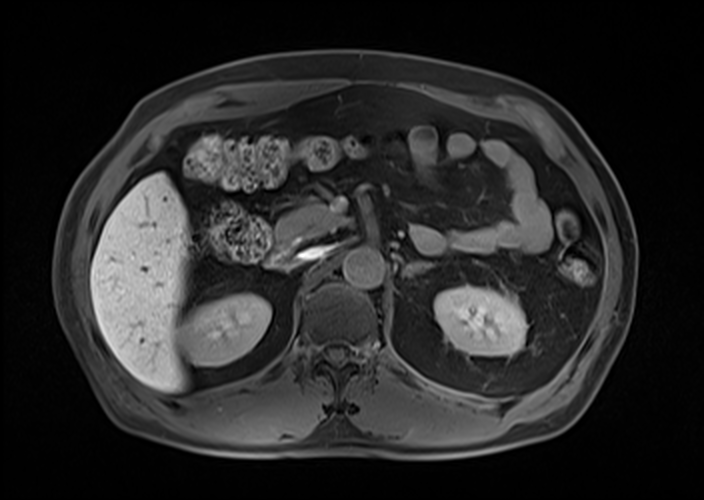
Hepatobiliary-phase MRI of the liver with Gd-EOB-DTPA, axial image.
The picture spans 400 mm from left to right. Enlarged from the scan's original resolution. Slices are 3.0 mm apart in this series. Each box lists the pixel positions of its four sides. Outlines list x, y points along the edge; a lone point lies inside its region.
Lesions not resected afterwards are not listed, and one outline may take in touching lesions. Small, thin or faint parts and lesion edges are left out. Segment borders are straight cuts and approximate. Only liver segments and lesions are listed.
Segment 5 lies at outline (156, 172) (165, 172) (187, 214) (183, 279) (90, 279) (90, 264) (108, 216) (138, 182). Segment 6: outline (90, 280) (183, 280) (181, 303) (175, 316) (175, 349) (187, 370) (187, 385) (181, 393) (160, 393) (140, 383) (112, 355) (96, 323).